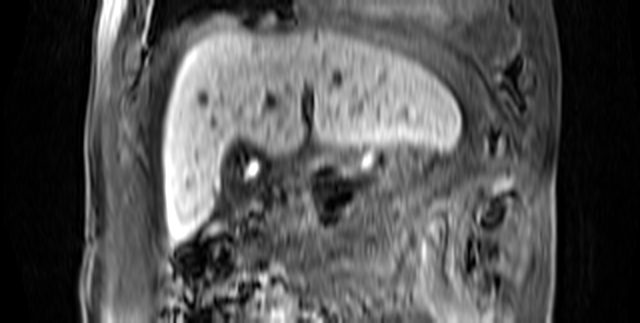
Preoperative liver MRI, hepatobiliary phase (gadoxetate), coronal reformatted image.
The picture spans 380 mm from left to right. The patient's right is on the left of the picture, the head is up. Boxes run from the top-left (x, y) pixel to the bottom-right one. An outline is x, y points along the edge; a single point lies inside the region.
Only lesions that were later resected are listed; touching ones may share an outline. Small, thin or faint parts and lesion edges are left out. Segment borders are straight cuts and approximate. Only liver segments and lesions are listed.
Segment II: outline 327,30 342,30 345,35 352,35 354,40 372,40 374,45 388,45 390,50 400,50 403,56 417,61 437,79 317,80 326,49. Segment III lies at outline 315,80 438,80 449,92 459,112 459,134 447,150 442,150 440,145 418,145 416,140 389,140 387,145 328,145 326,140 318,139 314,129 312,82. Segment IV is seen at outline 227,15 251,35 325,31 323,59 315,79 301,92 305,129 295,150 270,155 246,135 232,135 224,54. Segment V is seen at outline 169,106 229,106 231,127 231,139 219,162 219,185 213,193 207,215 190,231 181,231 178,236 168,220 166,205 164,137. Segment VIII lies at outline 217,15 225,16 223,54 227,77 225,94 229,105 170,105 184,56 191,45 202,39 210,28 210,21.